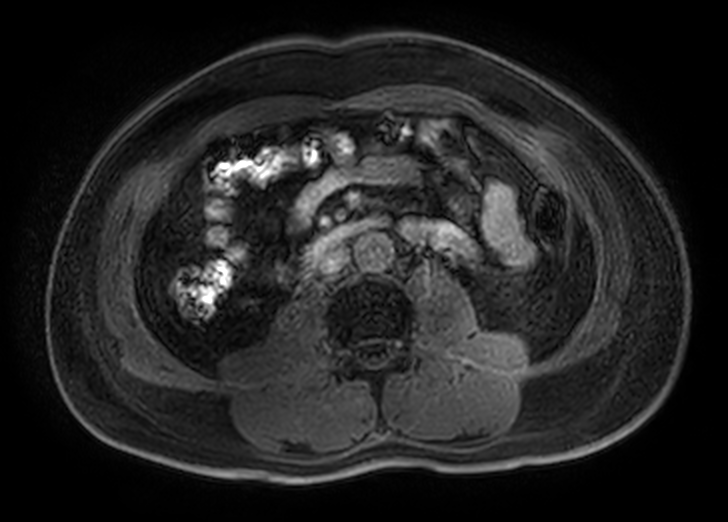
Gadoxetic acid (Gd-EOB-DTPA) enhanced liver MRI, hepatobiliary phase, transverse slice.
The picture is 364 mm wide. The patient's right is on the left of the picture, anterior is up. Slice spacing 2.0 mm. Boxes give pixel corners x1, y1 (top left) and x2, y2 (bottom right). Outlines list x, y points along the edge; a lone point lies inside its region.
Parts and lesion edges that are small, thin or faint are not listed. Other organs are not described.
{"right back muscle group (paraspinal)": "x1=232 y1=366 x2=369 y2=451", "left back muscle group (paraspinal)": "x1=384 y1=362 x2=519 y2=439"}